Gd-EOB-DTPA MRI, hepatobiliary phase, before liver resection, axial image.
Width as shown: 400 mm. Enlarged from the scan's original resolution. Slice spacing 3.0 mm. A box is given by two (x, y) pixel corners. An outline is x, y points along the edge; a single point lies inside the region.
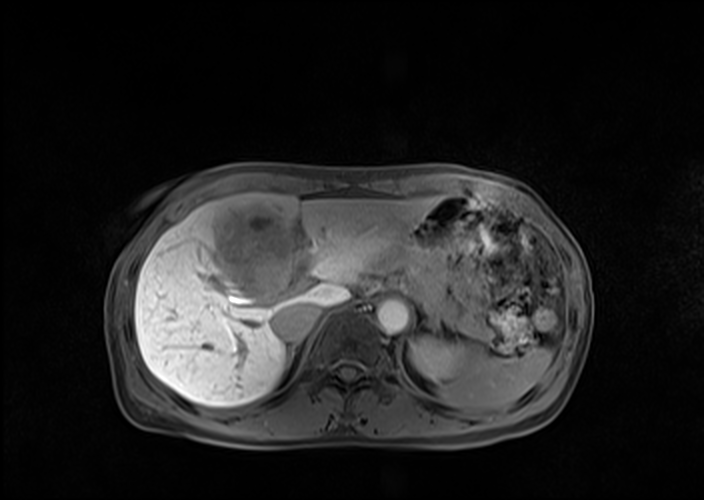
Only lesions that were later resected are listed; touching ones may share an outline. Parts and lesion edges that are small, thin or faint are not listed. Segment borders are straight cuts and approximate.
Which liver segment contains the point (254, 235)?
Segment IV.
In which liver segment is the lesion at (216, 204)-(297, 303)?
Segment IV.
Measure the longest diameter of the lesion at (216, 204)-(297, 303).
About 58 mm.
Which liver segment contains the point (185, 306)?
Segment VIII.
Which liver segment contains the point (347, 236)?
Segment III.
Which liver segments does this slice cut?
Segments I, III, IV, VII and VIII.
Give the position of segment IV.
Outline (234, 194) (273, 194) (303, 202) (301, 223) (295, 228) (297, 255) (293, 287) (281, 297) (260, 289) (249, 279) (222, 267) (170, 233) (174, 224) (196, 208).
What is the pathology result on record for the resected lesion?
Hepatocellular carcinoma.